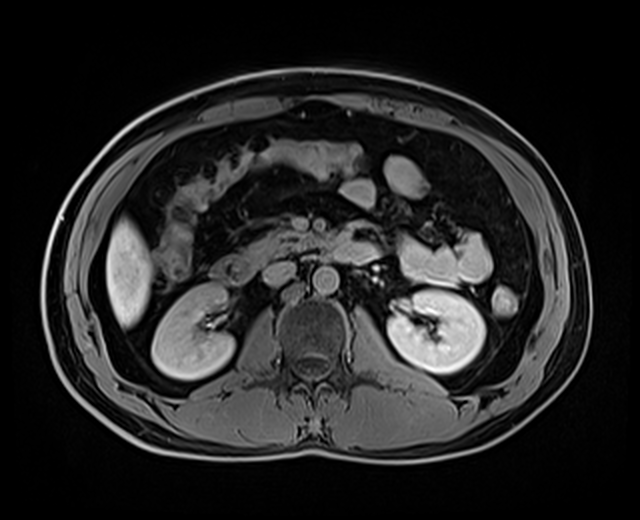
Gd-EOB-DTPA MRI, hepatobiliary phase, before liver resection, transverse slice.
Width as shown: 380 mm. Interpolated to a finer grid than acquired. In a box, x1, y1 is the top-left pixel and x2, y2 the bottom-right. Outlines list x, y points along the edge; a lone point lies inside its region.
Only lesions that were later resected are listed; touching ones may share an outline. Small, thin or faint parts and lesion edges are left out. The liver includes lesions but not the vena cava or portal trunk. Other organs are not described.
Anatomy and findings:
- Liver: x1=106 y1=222 x2=149 y2=325
- Right paraspinal musculature: x1=168 y1=388 x2=305 y2=443
- Left paraspinal musculature: x1=320 y1=386 x2=461 y2=447
This slice passes through no resected lesion.